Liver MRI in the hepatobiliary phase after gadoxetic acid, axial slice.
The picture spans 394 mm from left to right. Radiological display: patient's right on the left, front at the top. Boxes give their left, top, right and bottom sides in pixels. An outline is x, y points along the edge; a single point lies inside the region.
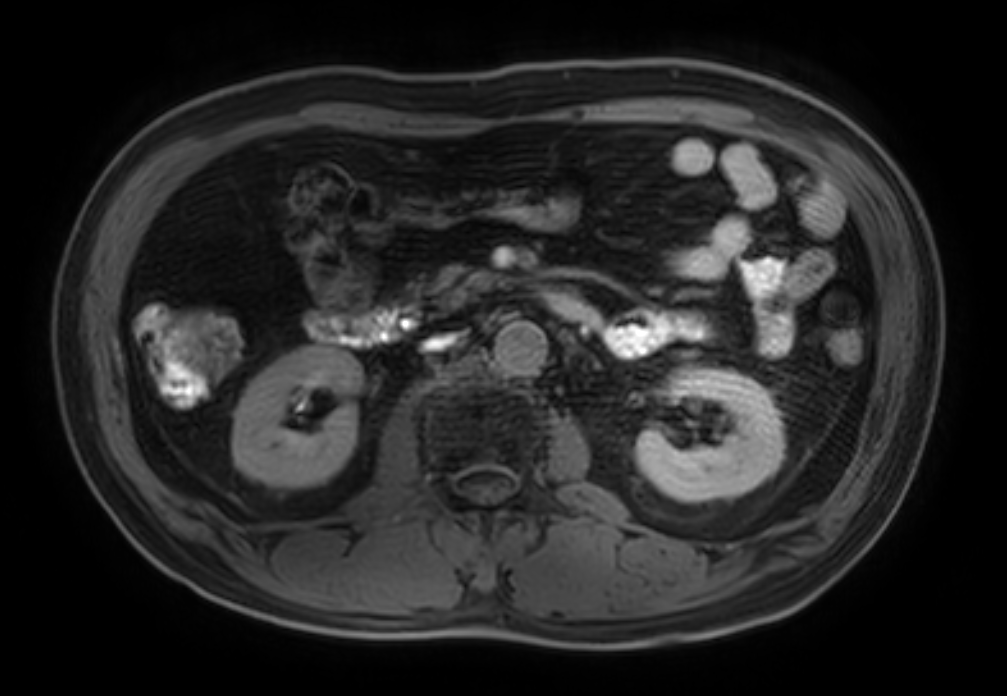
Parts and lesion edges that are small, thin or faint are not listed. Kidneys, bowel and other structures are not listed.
{"right paraspinal musculature": "outline (410, 511) (454, 522) (478, 536) (476, 567) (462, 577) (462, 597) (452, 607) (422, 605) (405, 612) (342, 608) (292, 595) (273, 575) (272, 553) (288, 538) (388, 522)", "left paraspinal musculature": "outline (578, 515) (704, 555) (708, 559) (704, 586) (665, 606) (607, 616) (574, 616) (560, 610) (540, 613) (525, 607) (516, 600) (512, 573) (498, 560) (498, 544) (506, 529) (535, 522) (544, 533) (557, 519)"}